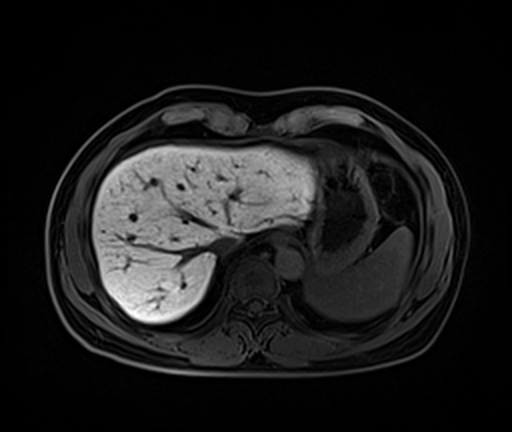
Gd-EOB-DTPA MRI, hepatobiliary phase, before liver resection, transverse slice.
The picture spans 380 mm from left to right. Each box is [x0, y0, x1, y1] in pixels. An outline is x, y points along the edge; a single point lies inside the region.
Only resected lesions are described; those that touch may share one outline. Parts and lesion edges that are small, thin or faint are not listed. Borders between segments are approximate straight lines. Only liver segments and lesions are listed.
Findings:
- S2: outline 180,146 218,150 275,148 303,158 309,164 313,176 313,195 305,217 295,223 270,225 249,233 214,231
- S4: outline 158,146 179,146 211,229 108,175 120,162 148,148
- S7: outline 200,252 209,252 215,256 207,287 195,305 167,321 142,321 132,317 108,293 102,281 100,268 176,254 195,256
- S8: outline 106,176 221,235 203,247 186,249 185,253 100,267 92,241 92,216 100,186
No resected lesion lies on this slice.